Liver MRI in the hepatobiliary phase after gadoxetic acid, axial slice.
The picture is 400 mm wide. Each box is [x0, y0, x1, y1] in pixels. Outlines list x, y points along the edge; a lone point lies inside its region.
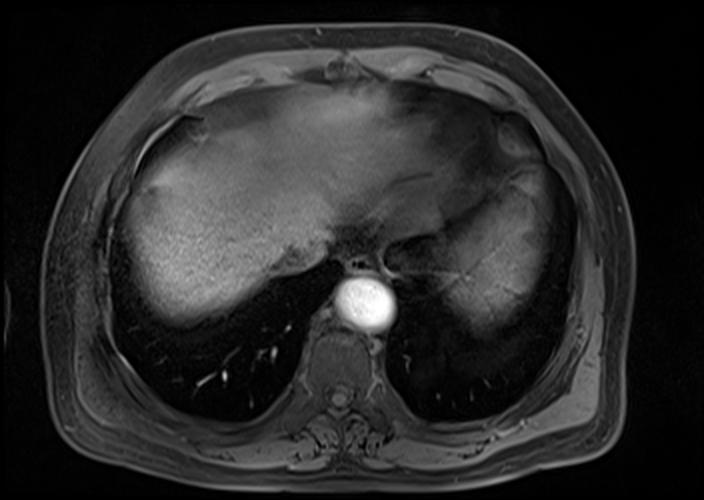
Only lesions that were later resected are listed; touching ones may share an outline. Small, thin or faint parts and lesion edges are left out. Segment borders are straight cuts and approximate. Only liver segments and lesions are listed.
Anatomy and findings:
- S2: outline 340,94 363,96 373,104 369,151 357,169 335,190 321,229 312,231 276,130 294,118 301,120 310,106
- S4: outline 228,130 266,136 275,132 311,230 305,239 280,245 182,159 195,156 204,144
- S7: outline 248,284 235,297 216,303 211,307 202,307 191,311 172,311 168,309 170,306 177,306 184,302 191,302 198,298 205,298 212,294 219,294
- S8: outline 178,158 267,232 279,244 279,253 247,285 164,307 148,297 138,277 132,252 126,247 126,218 152,172 169,166